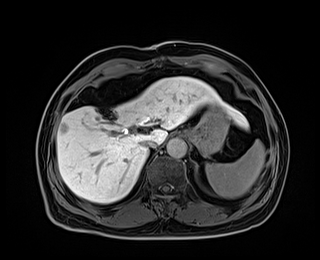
Liver MRI in the hepatobiliary phase after gadoxetic acid, axial slice.
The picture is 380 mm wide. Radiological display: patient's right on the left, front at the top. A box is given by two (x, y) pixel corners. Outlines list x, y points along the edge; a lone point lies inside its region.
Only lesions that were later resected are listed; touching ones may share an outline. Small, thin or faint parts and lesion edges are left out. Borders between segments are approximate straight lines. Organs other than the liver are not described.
Segment I occupies outline (157, 128) (164, 129) (167, 132) (167, 134) (164, 140) (161, 143) (159, 144) (154, 141) (143, 140) (141, 138) (141, 135) (148, 134) (154, 129) (156, 129). Segment II: outline (171, 77) (189, 77) (203, 82) (216, 93) (219, 101) (204, 103) (198, 106) (185, 120) (174, 127) (170, 129) (162, 128) (158, 120) (151, 86) (161, 79) and outline (228, 107) (229, 108) (231, 108) (232, 109) (237, 111) (238, 112) (239, 112) (245, 118) (245, 119) (248, 124) (247, 128) (245, 128) (244, 127) (241, 126) (234, 120) (234, 119) (232, 117) (232, 116) (228, 112). Segment IV occupies outline (149, 87) (150, 87) (157, 119) (140, 125) (127, 125) (119, 120) (116, 113) (116, 108) (138, 98). Segment VII occupies outline (137, 142) (140, 142) (140, 145) (146, 149) (147, 154) (131, 188) (127, 193) (115, 200) (100, 202) (77, 194) (66, 183) (60, 172) (58, 160) (60, 157). Segment VIII occupies outline (86, 106) (92, 107) (103, 120) (109, 123) (114, 123) (118, 120) (125, 124) (128, 126) (125, 128) (123, 133) (138, 134) (142, 140) (58, 157) (57, 135) (63, 117) (74, 110). The liver lesion is seen at outline (62, 122) (64, 122) (68, 126) (69, 128) (67, 130) (67, 131) (65, 134) (60, 135) (58, 133) (58, 130) (59, 129) (59, 126), lying in segment VIII, measuring 17 mm on this slice, hypointense to the surrounding liver.